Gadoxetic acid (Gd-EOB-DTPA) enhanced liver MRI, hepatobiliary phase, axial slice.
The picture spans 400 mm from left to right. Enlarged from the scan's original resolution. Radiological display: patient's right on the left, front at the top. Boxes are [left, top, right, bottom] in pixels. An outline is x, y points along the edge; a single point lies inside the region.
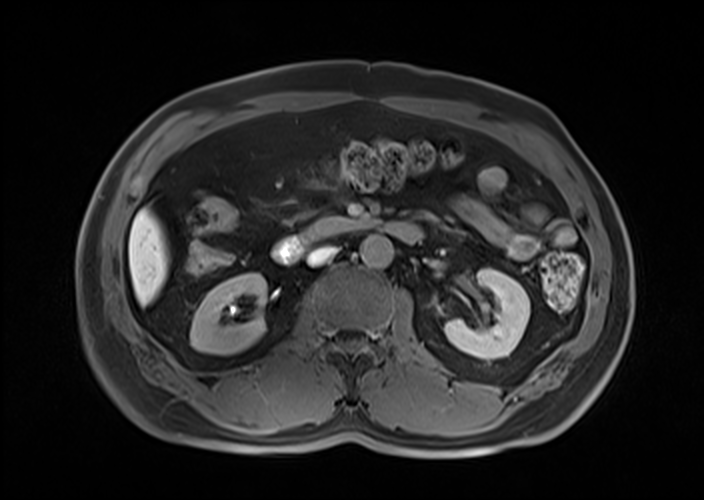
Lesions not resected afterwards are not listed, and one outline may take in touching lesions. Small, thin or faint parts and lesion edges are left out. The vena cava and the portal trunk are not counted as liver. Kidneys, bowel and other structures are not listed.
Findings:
- Liver: outline 140,208 153,212 165,238 165,281 149,305 138,305 130,275 130,228
- Right paraspinal musculature: outline 286,358 327,364 337,370 341,391 323,419 268,429 226,419 210,403 208,394 212,386 232,378 251,376
- Left paraspinal musculature: outline 386,364 413,364 443,376 448,384 467,384 489,390 497,396 497,411 475,427 447,433 418,431 382,421 372,415 360,395 360,376 370,368 381,368
No lesion that was later resected is cut by this slice.